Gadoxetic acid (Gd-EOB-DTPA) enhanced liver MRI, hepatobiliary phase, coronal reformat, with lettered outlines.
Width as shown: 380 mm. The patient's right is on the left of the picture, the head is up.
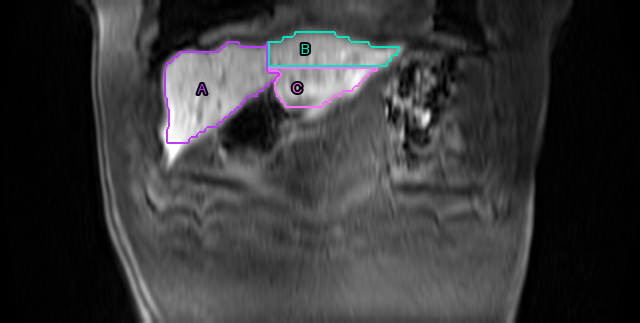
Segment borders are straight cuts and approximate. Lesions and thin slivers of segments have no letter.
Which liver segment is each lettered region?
A: segment IV
B: segment II
C: segment III